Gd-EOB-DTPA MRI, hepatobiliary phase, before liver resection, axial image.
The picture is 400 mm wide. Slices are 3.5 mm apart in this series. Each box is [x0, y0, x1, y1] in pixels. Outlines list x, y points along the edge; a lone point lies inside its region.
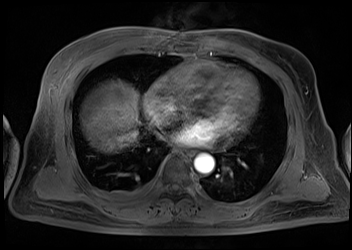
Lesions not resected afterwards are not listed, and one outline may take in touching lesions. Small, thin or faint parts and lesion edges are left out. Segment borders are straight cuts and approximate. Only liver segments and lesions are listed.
Segment VII lies at (109, 119).